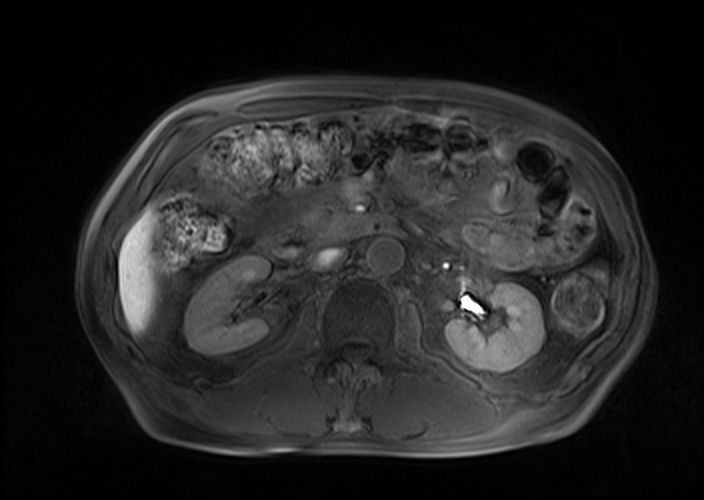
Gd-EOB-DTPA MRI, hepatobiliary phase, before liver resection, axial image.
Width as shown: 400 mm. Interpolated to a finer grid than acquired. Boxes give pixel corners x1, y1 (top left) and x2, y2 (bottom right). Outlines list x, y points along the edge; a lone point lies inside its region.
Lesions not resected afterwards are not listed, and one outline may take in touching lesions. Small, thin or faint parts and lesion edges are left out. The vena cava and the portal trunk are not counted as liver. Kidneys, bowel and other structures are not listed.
Liver: outline 146,212 149,212 147,271 151,272 151,309 147,325 141,333 136,333 128,329 128,318 120,299 120,250 128,232. The right paraspinal muscle group (erector spinae) lies at (295, 401). The left paraspinal muscle group (erector spinae) occupies outline 398,376 429,376 465,388 487,398 495,408 495,417 485,429 469,435 428,439 428,430 422,429 415,435 384,437 374,418 364,413 362,392 364,384 372,380 393,382.